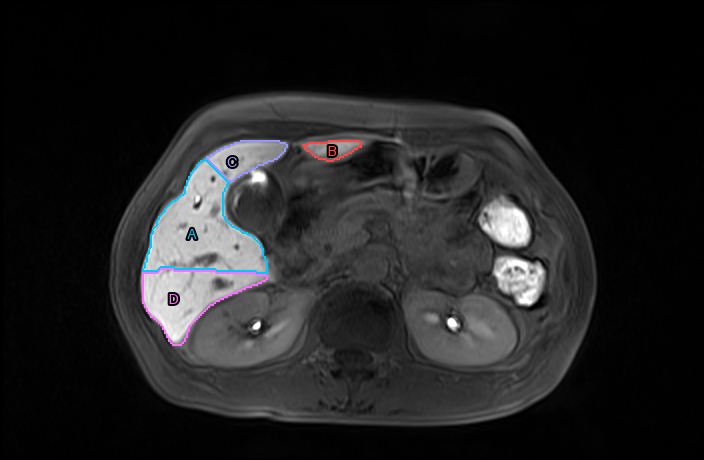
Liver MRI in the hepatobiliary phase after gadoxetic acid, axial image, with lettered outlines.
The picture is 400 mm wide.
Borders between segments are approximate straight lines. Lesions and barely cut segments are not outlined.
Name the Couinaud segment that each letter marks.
A: segment V
B: segment III
C: segment IV
D: segment VI